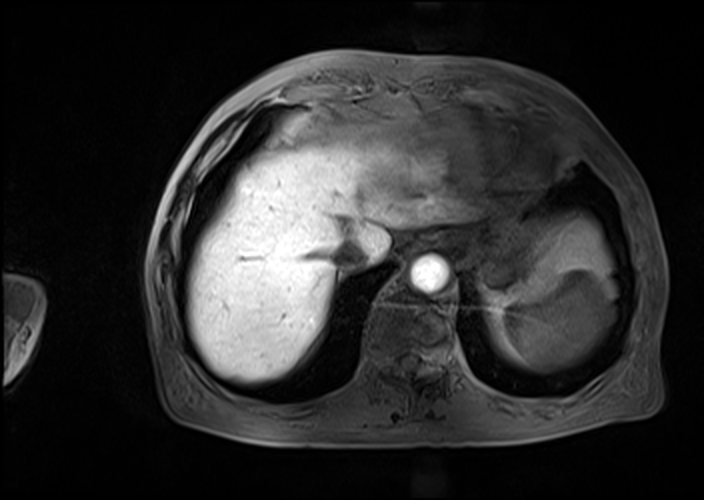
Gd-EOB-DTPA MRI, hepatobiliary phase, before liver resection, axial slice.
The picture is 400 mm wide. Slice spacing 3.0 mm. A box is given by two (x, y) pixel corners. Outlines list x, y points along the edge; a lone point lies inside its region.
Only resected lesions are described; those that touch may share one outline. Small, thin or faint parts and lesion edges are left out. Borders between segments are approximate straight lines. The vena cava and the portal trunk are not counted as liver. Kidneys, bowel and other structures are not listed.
The liver is seen at outline (376, 142) (401, 150) (437, 174) (465, 206) (467, 219) (409, 229) (386, 227) (391, 236) (389, 249) (373, 265) (368, 265) (368, 258) (349, 235) (344, 237) (331, 254) (335, 265) (325, 317) (295, 361) (285, 371) (263, 379) (218, 375) (194, 345) (186, 296) (200, 240) (238, 180) (254, 164) (274, 156) (301, 154) (332, 144) (367, 146). Spleen: (514, 288)-(597, 363).